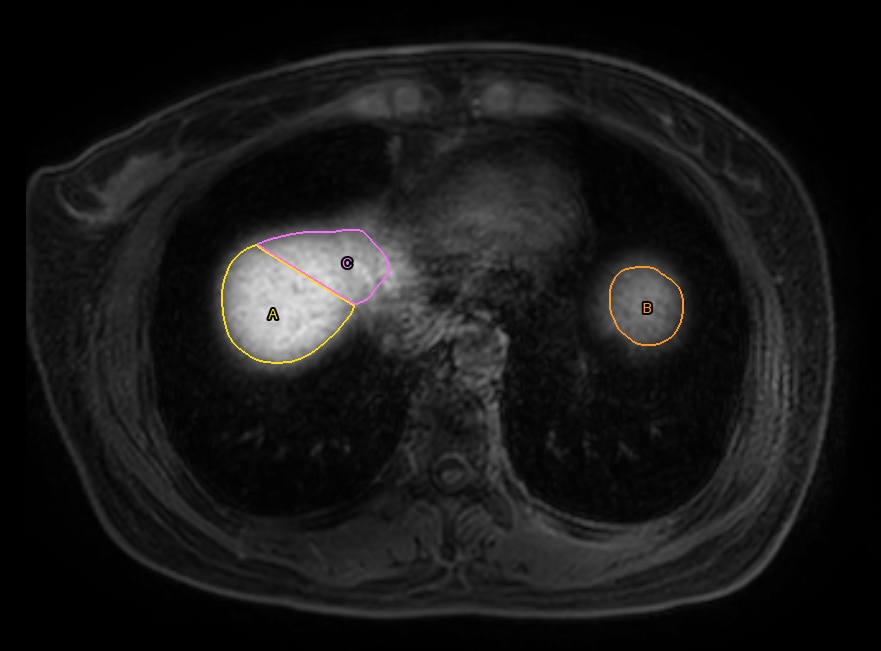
Hepatobiliary-phase MRI of the liver with Gd-EOB-DTPA, axial slice, with lettered outlines.
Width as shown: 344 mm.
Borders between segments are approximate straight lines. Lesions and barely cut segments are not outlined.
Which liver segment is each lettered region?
A: segment VIII
B: segment II
C: segment IV